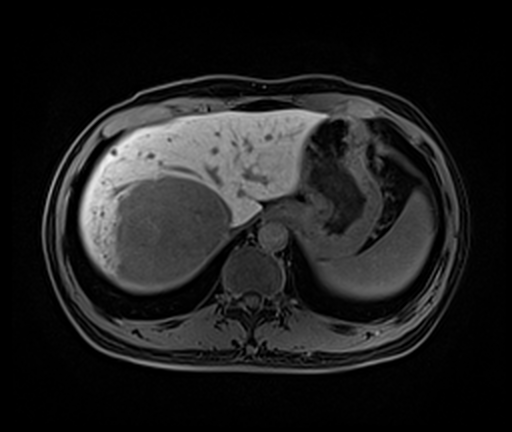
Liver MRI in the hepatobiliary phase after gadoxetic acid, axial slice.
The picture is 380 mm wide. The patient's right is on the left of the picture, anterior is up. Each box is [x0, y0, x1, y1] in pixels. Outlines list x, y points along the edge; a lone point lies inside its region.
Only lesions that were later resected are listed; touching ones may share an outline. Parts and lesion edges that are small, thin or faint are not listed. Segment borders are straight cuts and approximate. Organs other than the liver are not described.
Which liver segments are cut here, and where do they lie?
Segment 1 lies at (243, 207). Segment 2 lies at (271, 142). Segment 4 lies at (216, 135). Segment 7 lies at (141, 247). Segment 8 lies at (160, 166). The liver lesion is seen at [110, 180, 227, 285], in segment 7, partly also segment 8, measuring 96 mm on this slice, darker than the surrounding parenchyma.